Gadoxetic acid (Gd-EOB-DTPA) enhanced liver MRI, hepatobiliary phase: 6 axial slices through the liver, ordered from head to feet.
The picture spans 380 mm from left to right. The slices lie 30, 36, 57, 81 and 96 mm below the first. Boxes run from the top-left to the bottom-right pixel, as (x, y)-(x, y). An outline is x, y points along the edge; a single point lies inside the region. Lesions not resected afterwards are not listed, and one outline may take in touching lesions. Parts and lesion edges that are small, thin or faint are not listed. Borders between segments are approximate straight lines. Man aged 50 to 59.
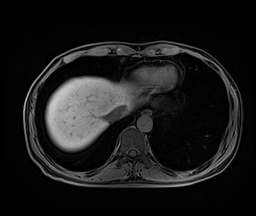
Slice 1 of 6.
Shows segments 2, 4, 7 and 8.
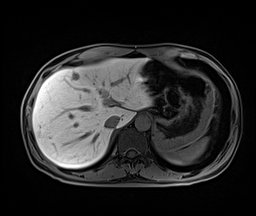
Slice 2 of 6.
Shows segments 1, 2, 4, 7 and 8. Lesion 1 at (36, 131)-(41, 136), lying in segment 8, longest diameter 9 mm here. Lesion 2 at (72, 72)-(79, 80), in segment 4, longest diameter 14 mm here, darker than the surrounding parenchyma.
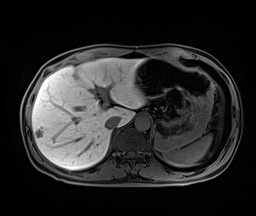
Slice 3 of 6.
Shows segments 1, 3, 4, 7 and 8. Lesion 1 at (35, 128)-(42, 138), located in segment 8, 16 mm across on this slice, hypointense to the surrounding liver. Lesion 2 at (72, 72)-(79, 79), in segment 4, longest diameter 13 mm here, darker than the surrounding parenchyma.
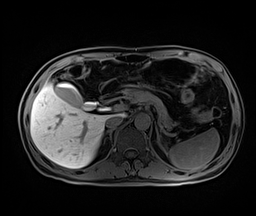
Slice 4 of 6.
Shows segments 5 and 6.
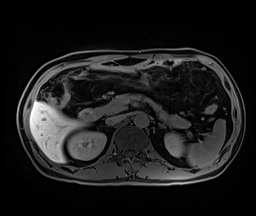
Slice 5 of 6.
Shows segments 5 and 6.
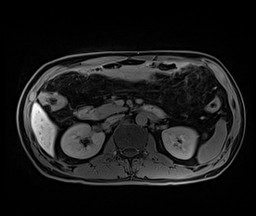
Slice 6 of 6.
Shows the liver.
Overall: lesion 1 in segment 8, extending into segment 5, up to 16 mm across; lesion 2 in segment 4, up to 14 mm across; later resected. Pathology result on record: hepatic metastasis.